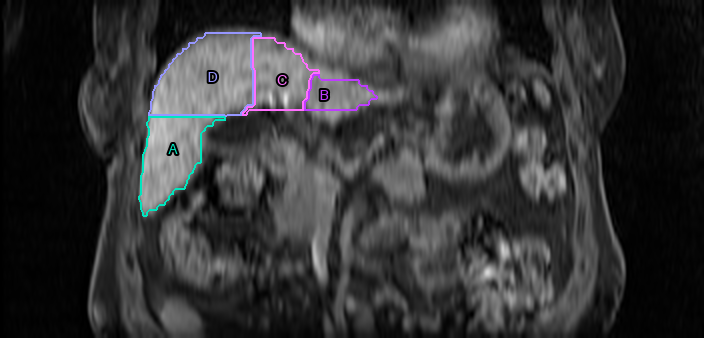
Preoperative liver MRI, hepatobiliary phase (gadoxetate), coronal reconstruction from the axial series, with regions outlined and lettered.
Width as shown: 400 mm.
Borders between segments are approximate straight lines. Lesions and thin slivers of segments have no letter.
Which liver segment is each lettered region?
A: Couinaud segment V
B: Couinaud segment II
C: Couinaud segment IV
D: Couinaud segment VIII